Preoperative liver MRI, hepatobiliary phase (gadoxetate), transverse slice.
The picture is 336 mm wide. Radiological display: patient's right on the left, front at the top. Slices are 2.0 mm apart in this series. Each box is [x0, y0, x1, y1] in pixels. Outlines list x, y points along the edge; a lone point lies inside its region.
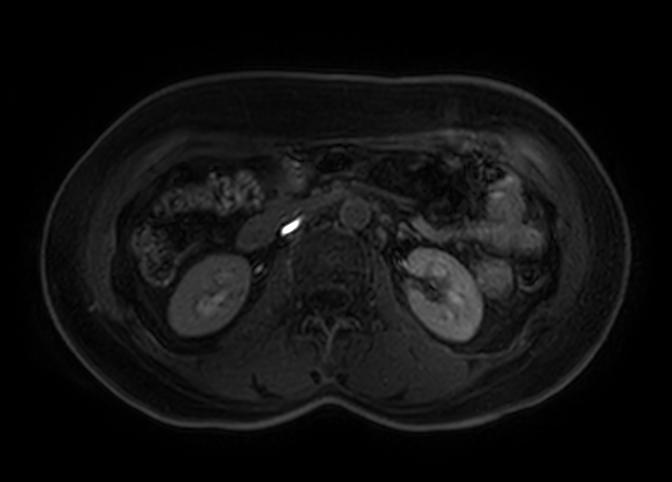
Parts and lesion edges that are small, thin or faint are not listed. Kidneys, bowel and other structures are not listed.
Anatomy and findings:
- Right paraspinal muscle group (erector spinae): [202, 340, 317, 401]
- Left paraspinal muscle group (erector spinae): [348, 332, 465, 401]